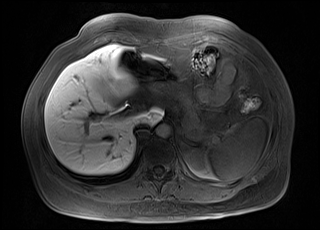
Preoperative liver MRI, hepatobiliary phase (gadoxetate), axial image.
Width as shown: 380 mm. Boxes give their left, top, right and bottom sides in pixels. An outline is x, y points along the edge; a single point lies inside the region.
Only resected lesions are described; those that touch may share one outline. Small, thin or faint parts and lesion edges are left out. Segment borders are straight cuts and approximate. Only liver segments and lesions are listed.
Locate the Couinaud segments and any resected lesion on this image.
Segment I lies at outline (153, 108) (160, 109) (163, 112) (162, 117) (155, 124) (151, 125) (146, 122) (135, 122) (134, 121) (134, 118) (136, 116) (143, 114). Segment IV: outline (109, 45) (116, 45) (120, 48) (117, 56) (117, 65) (131, 78) (134, 85) (133, 89) (128, 94) (114, 98) (108, 98) (74, 65) (75, 62) (85, 58) (96, 50). Segment VII is seen at outline (130, 133) (134, 139) (131, 159) (123, 168) (117, 171) (104, 173) (84, 173) (68, 167) (56, 156) (48, 139) (48, 137) (52, 136) (71, 134) (103, 136) (105, 139) (107, 139) (114, 135) (120, 136). Segment VIII: outline (72, 64) (108, 99) (110, 105) (110, 109) (107, 111) (91, 111) (87, 115) (87, 120) (93, 122) (105, 118) (114, 120) (132, 119) (131, 132) (126, 131) (108, 135) (82, 133) (47, 135) (45, 126) (47, 99) (59, 76).
No lesion that was later resected is cut by this slice.